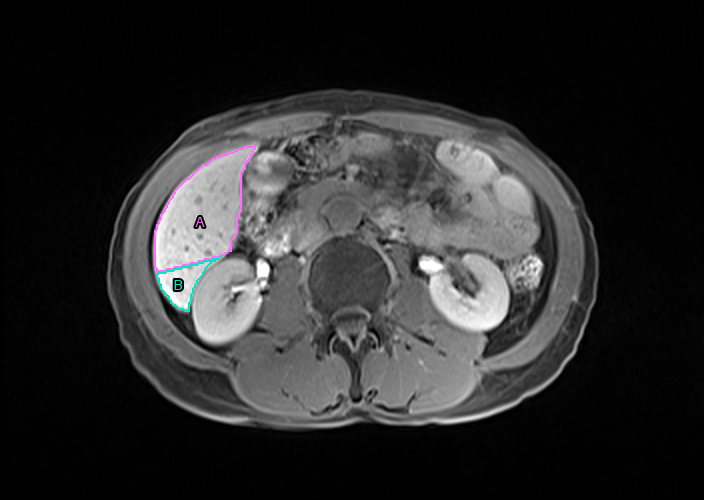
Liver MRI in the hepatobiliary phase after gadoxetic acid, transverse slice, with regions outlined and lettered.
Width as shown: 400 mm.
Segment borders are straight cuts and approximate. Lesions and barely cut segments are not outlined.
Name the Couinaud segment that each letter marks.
A: segment V (right anterior section, inferior)
B: segment VI (right posterior section, inferior)